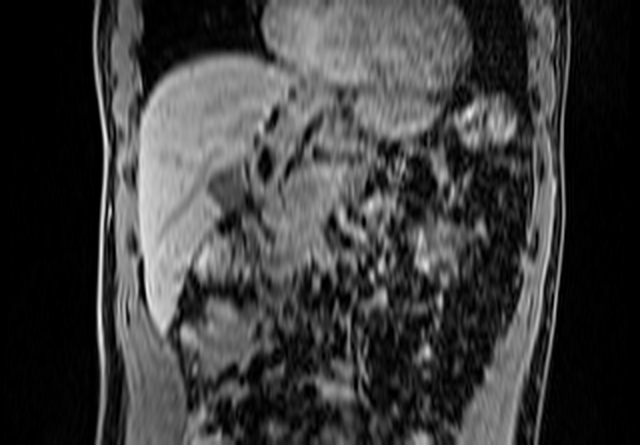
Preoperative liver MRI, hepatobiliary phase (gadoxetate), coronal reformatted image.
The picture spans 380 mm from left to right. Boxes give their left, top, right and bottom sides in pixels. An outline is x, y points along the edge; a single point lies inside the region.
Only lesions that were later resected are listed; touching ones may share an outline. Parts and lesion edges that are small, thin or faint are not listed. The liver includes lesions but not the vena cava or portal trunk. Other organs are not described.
The liver lies at outline (212, 51) (257, 56) (267, 66) (296, 76) (299, 84) (291, 85) (271, 107) (261, 135) (247, 142) (242, 161) (205, 173) (203, 180) (219, 211) (191, 244) (193, 256) (185, 264) (175, 312) (165, 332) (157, 333) (140, 251) (136, 137) (144, 102) (160, 77) (181, 61).